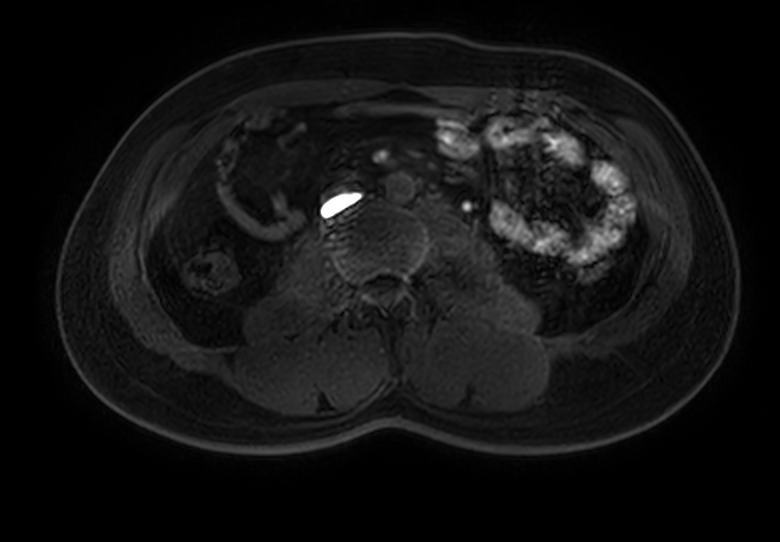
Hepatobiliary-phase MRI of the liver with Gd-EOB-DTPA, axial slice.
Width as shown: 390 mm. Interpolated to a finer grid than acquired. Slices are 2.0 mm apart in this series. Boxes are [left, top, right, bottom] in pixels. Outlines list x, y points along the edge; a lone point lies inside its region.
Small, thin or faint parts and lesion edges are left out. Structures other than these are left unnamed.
{"right back muscle group (paraspinal)": "[236, 318, 385, 411]", "left back muscle group (paraspinal)": "[400, 308, 547, 413]"}